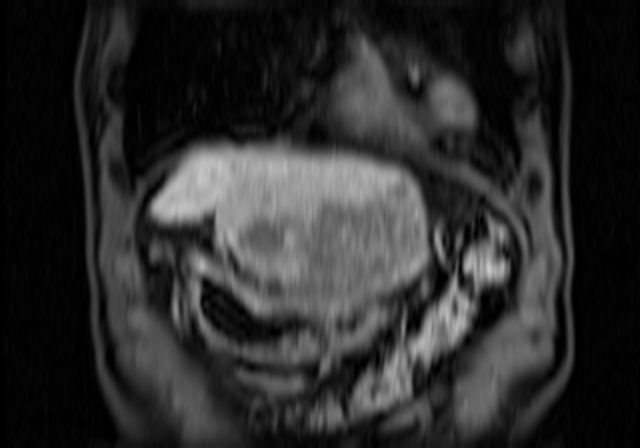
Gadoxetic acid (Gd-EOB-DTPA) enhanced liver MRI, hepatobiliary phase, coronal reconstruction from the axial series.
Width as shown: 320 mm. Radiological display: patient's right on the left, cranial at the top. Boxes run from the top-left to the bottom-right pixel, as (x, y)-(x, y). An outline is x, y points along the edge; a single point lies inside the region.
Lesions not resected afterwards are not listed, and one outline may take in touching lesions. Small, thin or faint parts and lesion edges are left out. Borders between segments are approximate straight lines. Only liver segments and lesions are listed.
S2: outline (261, 140) (267, 147) (271, 140) (275, 147) (290, 147) (293, 154) (362, 154) (365, 161) (398, 161) (399, 173) (408, 175) (409, 181) (228, 181) (229, 175) (238, 175) (252, 159). S3: outline (227, 181) (418, 182) (423, 236) (431, 239) (427, 257) (408, 286) (391, 286) (368, 300) (279, 307) (276, 300) (260, 299) (282, 285) (276, 274) (243, 265) (234, 251) (216, 243) (212, 197) (218, 183). S4: outline (187, 140) (258, 140) (259, 145) (238, 174) (217, 183) (211, 197) (215, 216) (205, 216) (202, 223) (155, 223) (148, 215) (150, 197) (161, 182) (172, 180) (166, 169) (178, 168) (188, 159) (178, 152). The lesion lies at outline (395, 182) (414, 182) (425, 211) (425, 250) (404, 286) (328, 307) (260, 299) (286, 274) (243, 265) (234, 232) (247, 210) (270, 208) (256, 201) (263, 189) (314, 217) (313, 196), lying in S3, longest diameter 96 mm here, darker than the surrounding parenchyma.